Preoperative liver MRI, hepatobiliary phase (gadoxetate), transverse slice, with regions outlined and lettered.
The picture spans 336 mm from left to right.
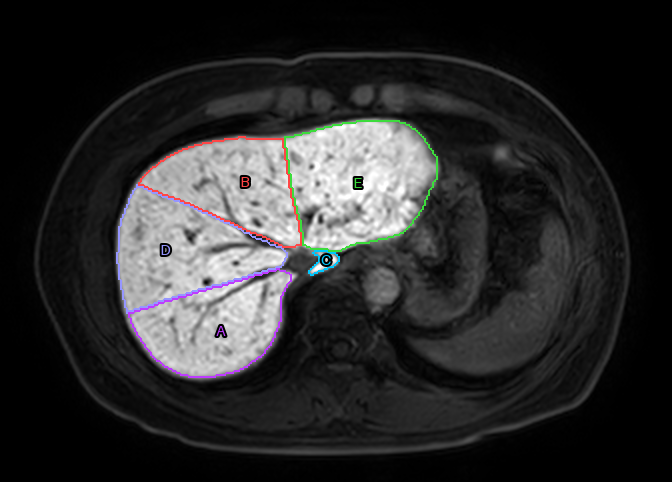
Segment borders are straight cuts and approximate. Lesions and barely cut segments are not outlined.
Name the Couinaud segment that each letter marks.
A: segment VII
B: segment IV
C: segment I
D: segment VIII
E: segment II